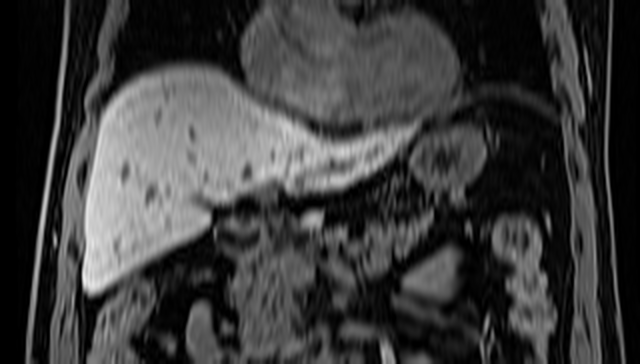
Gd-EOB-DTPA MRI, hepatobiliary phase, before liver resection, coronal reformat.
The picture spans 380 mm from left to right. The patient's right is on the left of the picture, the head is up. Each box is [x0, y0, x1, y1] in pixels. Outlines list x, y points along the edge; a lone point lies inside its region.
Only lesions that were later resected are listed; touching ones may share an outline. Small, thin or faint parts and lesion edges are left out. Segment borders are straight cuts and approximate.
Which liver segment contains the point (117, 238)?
Segment V (right anterior section, inferior).
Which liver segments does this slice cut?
Segments II, III, IV, V and VIII.
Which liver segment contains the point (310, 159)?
Segment II (left lateral section, superior).
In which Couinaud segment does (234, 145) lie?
Segment IV (left medial section).